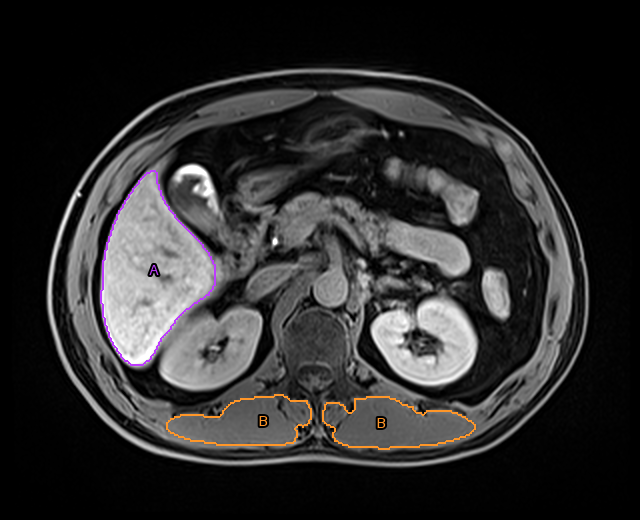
Preoperative liver MRI, hepatobiliary phase (gadoxetate), axial image, with lettered outlines.
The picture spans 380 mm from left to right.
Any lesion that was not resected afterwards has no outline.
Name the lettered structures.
A: liver
B: paraspinal muscle group